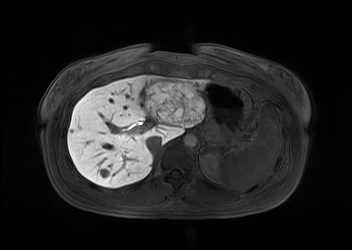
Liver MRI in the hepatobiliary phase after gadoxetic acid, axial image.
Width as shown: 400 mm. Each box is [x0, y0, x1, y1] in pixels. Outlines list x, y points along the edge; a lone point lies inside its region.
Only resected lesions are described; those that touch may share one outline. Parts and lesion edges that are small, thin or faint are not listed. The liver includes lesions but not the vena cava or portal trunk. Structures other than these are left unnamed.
Anatomy and findings:
- Liver: outline 143,75 207,79 209,82 200,92 206,100 206,115 200,123 183,128 184,132 164,144 162,144 160,135 150,135 144,142 152,155 151,169 148,174 134,183 108,188 85,177 72,161 67,144 72,112 75,105 90,90 106,86 113,81
- Spleen: outline 266,107 275,115 279,134 279,150 275,162 260,181 245,187 234,186 226,178 224,165 242,152 253,149 260,127 260,111
- Focal liver lesion: outline 158,82 177,84 193,83 195,89 206,100 207,110 205,118 200,123 190,127 171,125 158,119 154,115 148,102 148,92 150,88; longest diameter 72 mm here